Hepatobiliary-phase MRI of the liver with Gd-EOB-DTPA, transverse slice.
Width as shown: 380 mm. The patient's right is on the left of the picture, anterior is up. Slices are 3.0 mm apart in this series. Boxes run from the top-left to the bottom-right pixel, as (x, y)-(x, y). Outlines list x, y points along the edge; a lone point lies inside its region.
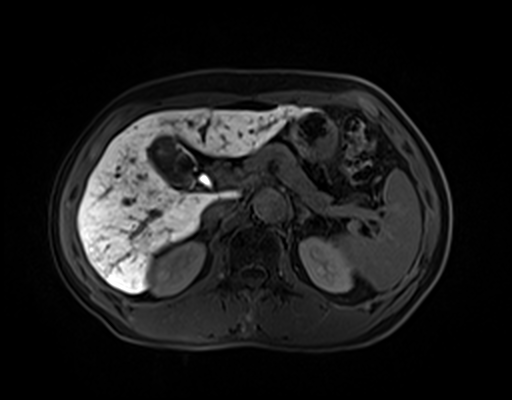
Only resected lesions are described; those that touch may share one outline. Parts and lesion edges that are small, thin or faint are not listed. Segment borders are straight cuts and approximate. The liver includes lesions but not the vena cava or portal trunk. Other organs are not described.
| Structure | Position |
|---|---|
| liver | outline (280, 106) (309, 111) (288, 117) (271, 137) (243, 155) (208, 153) (177, 131) (154, 135) (145, 155) (155, 173) (172, 190) (209, 194) (211, 201) (199, 212) (197, 227) (189, 235) (164, 243) (149, 256) (141, 291) (124, 291) (96, 271) (80, 237) (78, 212) (94, 168) (118, 134) (160, 112) (267, 112) |
| spleen | outline (398, 170) (405, 174) (415, 194) (419, 214) (417, 245) (409, 269) (391, 287) (378, 289) (358, 271) (356, 262) (342, 249) (342, 240) (344, 236) (361, 236) (366, 240) (373, 240) (380, 235) (388, 215) (386, 184) (390, 174) |
| right back muscle group (paraspinal) | (136, 292)-(247, 335) |
| left back muscle group (paraspinal) | (260, 296)-(365, 339) |
This slice passes through no resected lesion.